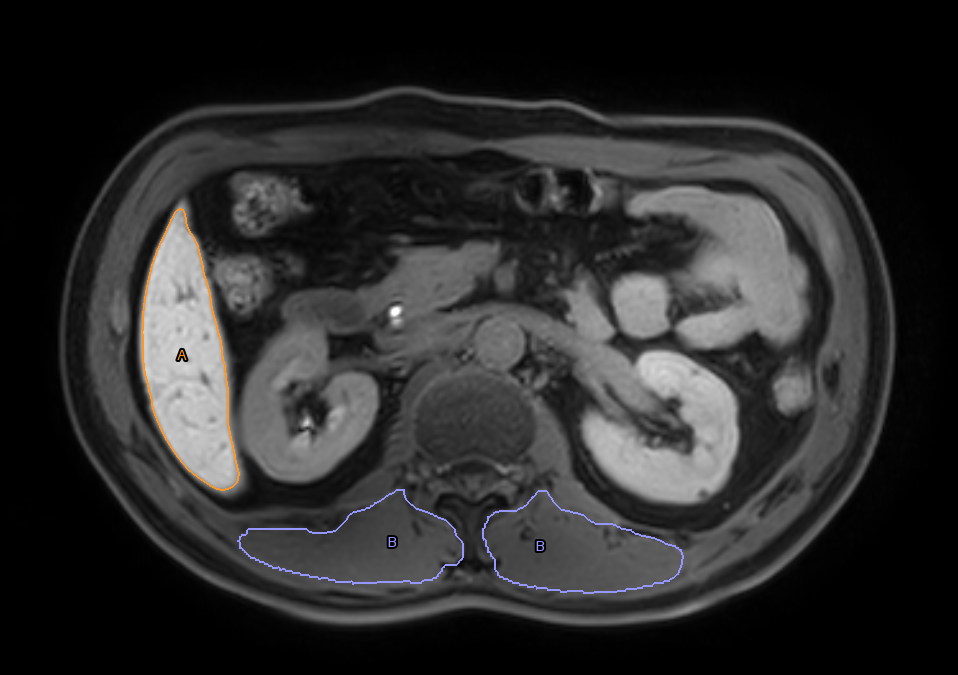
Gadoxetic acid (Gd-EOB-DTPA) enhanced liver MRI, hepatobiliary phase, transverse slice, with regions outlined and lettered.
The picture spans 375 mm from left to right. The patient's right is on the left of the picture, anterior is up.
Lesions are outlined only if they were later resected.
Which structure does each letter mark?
A: liver
B: paraspinal muscle group (erector spinae)